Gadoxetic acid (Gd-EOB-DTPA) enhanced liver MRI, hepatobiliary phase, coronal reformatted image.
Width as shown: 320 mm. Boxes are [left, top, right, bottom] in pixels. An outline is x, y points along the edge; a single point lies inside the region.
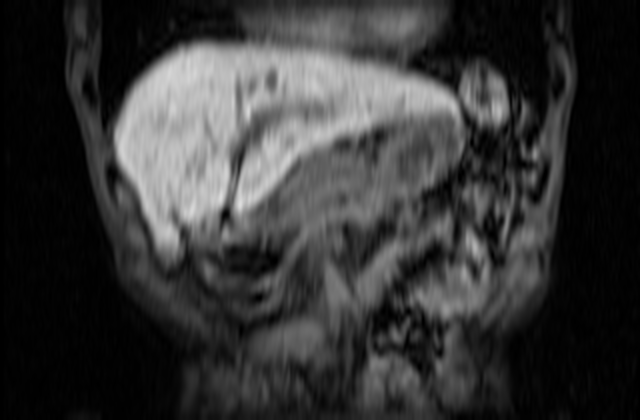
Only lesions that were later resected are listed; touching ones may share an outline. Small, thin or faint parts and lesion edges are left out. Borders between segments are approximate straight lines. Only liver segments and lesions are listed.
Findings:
- Segment II: (305, 78)
- Segment III: (285, 138)
- Segment IV: (221, 89)
- Segment V: (150, 163)
- Segment VIII: (147, 113)
No resected lesion lies on this slice.